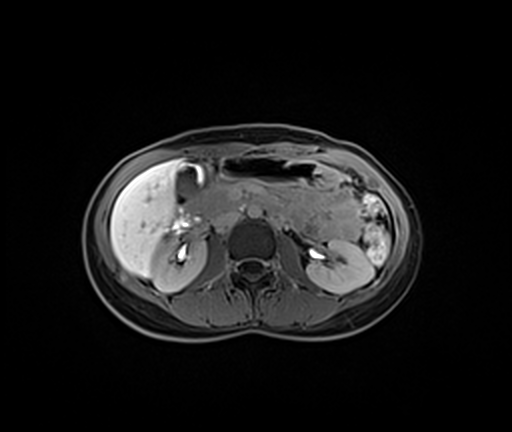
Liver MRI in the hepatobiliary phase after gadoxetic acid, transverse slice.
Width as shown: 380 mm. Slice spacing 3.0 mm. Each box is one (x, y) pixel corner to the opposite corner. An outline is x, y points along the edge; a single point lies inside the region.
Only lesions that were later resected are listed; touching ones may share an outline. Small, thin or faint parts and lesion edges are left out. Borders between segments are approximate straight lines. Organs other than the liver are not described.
Findings:
- Segment V: (112, 162) to (177, 225)
- Segment VI: (112, 224) to (165, 275)
No resected lesion lies on this slice.